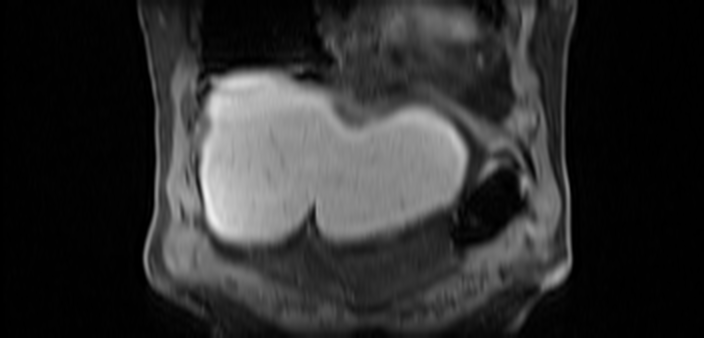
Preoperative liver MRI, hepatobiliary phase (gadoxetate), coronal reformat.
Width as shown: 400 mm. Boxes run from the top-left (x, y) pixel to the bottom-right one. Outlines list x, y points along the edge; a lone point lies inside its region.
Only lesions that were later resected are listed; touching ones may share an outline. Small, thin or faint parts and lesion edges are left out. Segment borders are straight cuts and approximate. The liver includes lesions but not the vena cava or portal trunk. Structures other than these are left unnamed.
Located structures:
- Liver: outline 235,74 278,74 305,90 318,90 349,132 411,106 438,116 465,154 455,199 433,205 432,216 398,231 367,231 368,242 325,242 315,201 278,247 225,242 206,209 202,170 214,130 212,96 223,79
No resected lesion lies on this slice.